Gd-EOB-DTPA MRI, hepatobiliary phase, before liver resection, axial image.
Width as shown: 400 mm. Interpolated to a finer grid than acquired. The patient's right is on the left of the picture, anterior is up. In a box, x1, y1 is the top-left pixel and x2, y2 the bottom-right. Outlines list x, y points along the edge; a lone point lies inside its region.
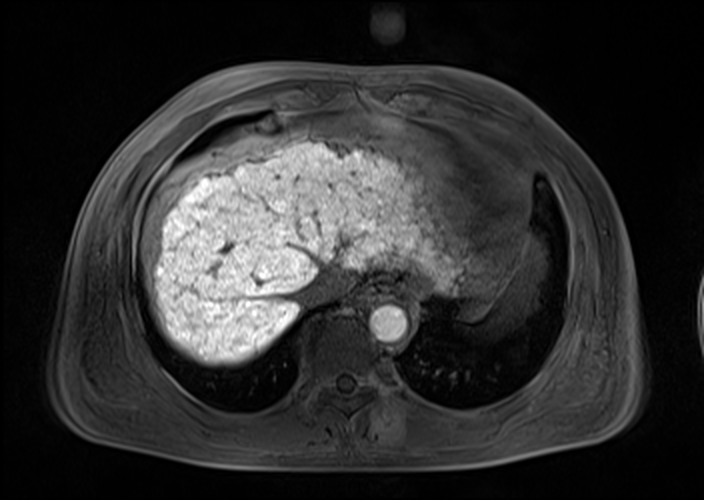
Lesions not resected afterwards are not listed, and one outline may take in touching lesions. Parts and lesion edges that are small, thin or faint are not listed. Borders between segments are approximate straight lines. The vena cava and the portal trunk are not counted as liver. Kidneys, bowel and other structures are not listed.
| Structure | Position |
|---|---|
| liver | outline 298,142 321,144 336,158 363,150 415,174 467,250 465,277 451,293 440,293 417,267 389,259 361,267 324,263 293,296 299,315 267,347 231,363 194,359 168,335 156,303 164,218 204,180 229,176 242,164 261,164 |
This slice passes through no resected lesion.